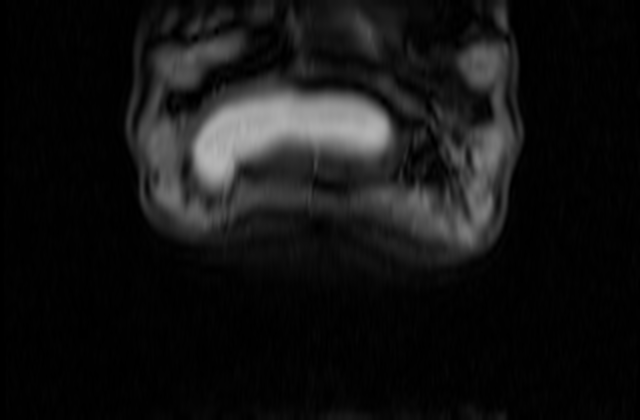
Gd-EOB-DTPA MRI, hepatobiliary phase, before liver resection, coronal reformatted image.
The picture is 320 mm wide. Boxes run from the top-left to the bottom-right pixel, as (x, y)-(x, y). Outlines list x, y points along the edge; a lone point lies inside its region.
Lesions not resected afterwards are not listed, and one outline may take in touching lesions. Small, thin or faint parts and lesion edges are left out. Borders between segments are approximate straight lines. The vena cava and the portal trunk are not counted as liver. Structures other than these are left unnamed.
The liver is seen at outline (283, 91) (294, 91) (297, 98) (376, 98) (381, 110) (391, 113) (397, 145) (391, 146) (388, 153) (331, 153) (328, 146) (263, 146) (260, 153) (237, 153) (218, 181) (209, 181) (206, 174) (201, 174) (194, 148) (208, 120) (214, 119) (223, 105) (242, 105) (245, 98) (280, 98).